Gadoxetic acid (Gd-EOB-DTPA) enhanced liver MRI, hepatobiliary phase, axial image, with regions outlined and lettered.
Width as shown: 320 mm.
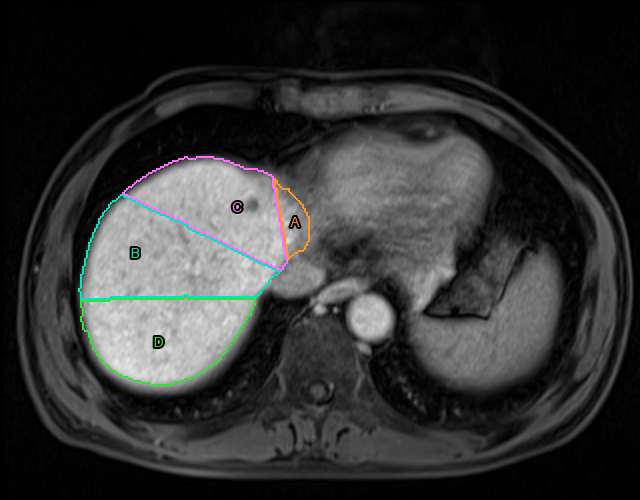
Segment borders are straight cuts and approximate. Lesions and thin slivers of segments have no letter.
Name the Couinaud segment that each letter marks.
A: segment II
B: segment VIII
C: segment IV
D: segment VII